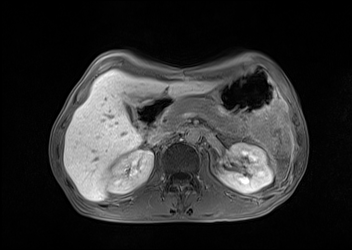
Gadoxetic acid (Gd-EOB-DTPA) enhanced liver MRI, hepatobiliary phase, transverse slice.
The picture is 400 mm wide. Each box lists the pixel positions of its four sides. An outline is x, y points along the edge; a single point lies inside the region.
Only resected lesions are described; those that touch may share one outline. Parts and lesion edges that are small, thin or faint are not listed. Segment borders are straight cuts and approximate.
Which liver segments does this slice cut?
S3, S4, S5 and S6.
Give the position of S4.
Outline (114, 69) (119, 69) (136, 78) (146, 78) (159, 81) (162, 83) (162, 92) (146, 95) (140, 99) (139, 102) (129, 104) (125, 102) (122, 96) (118, 82) (115, 79) (112, 70).
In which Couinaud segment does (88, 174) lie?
S6.